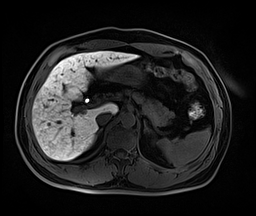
Preoperative liver MRI, hepatobiliary phase (gadoxetate), axial slice.
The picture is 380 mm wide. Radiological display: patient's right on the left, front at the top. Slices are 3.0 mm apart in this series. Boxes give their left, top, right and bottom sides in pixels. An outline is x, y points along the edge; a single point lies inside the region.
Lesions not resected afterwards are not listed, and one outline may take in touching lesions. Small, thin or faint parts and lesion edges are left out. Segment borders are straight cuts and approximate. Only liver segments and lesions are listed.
Segment I lies at (110, 107). Segment III: (100, 59). Segment IV is seen at (71, 71). Segment V lies at (51, 105). Segment VI is seen at (63, 141).